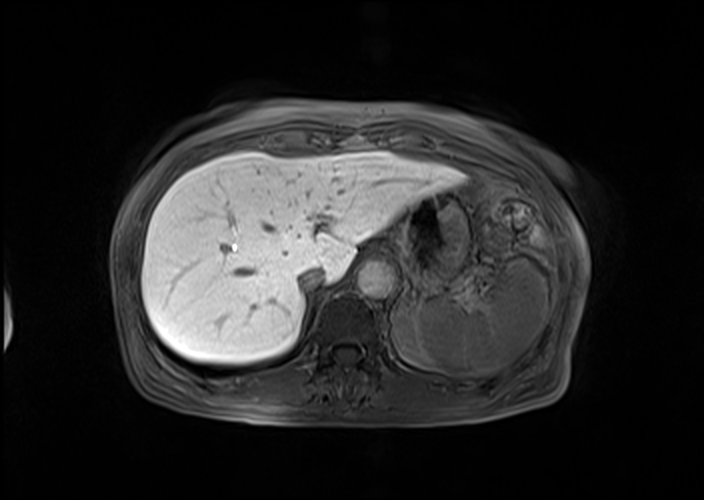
Hepatobiliary-phase MRI of the liver with Gd-EOB-DTPA, axial image.
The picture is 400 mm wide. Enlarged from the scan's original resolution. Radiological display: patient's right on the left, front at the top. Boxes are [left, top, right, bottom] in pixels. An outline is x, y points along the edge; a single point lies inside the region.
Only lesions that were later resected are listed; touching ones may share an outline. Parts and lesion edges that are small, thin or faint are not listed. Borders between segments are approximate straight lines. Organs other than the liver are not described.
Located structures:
- Segment 1: outline 320,234 345,240 357,250 345,275 331,283 326,281 326,274 321,269 306,271 302,259 304,246
- Segment 2: [320, 152, 465, 247]
- Segment 4: outline 230,154 321,158 319,223 309,230 309,241 303,246 301,257 210,163
- Segment 7: [144, 268, 303, 361]
- Segment 8: outline 204,164 211,164 303,260 305,271 144,267 146,234 156,206 178,178